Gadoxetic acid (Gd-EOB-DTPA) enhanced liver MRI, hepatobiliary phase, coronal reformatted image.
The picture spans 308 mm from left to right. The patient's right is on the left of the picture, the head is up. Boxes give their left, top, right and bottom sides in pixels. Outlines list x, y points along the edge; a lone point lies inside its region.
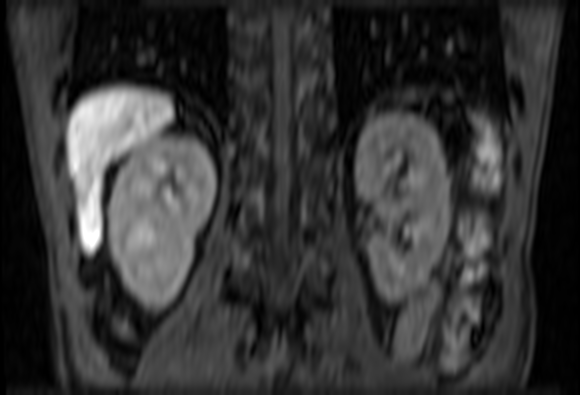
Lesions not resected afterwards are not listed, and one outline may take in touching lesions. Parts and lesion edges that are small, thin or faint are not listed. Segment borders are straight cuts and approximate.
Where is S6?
Outline (70, 165) (105, 165) (105, 169) (101, 172) (99, 192) (101, 228) (99, 241) (94, 249) (85, 249) (80, 235) (78, 222) (80, 192) (76, 189).
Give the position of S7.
Outline (107, 86) (164, 92) (173, 116) (156, 137) (131, 144) (108, 164) (70, 164) (72, 113) (89, 92) (104, 92).
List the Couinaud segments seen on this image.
S6 and S7.
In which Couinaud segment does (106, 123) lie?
S7.